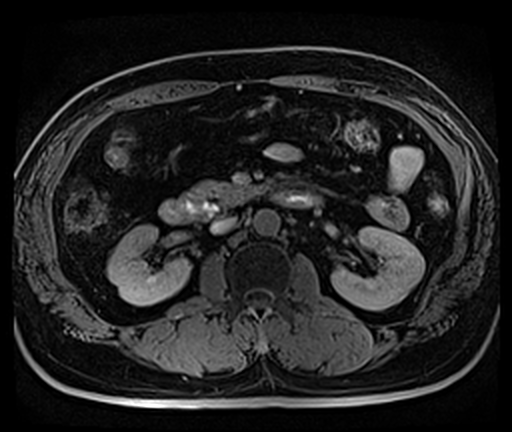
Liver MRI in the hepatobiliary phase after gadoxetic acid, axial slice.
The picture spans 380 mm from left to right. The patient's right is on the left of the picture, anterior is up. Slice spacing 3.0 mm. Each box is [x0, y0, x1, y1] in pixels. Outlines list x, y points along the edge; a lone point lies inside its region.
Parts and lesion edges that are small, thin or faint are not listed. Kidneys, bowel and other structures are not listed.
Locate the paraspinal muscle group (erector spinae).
The right paraspinal muscle group (erector spinae) is seen at outline 200,314 228,336 236,322 247,324 249,349 241,350 245,363 239,371 208,371 202,363 198,377 170,371 142,353 150,326 169,322 175,332 180,322. The left paraspinal muscle group (erector spinae) is seen at outline 298,314 312,320 357,322 371,336 371,357 353,371 335,375 320,371 327,359 313,369 288,369 280,354 264,341 264,330 283,322 293,336.